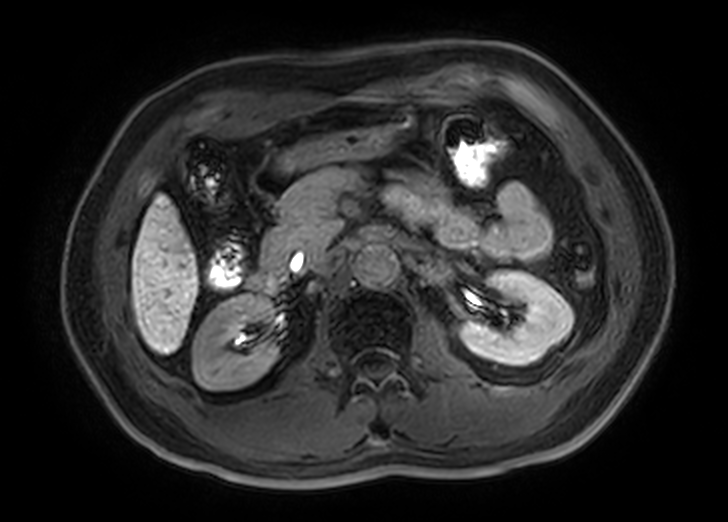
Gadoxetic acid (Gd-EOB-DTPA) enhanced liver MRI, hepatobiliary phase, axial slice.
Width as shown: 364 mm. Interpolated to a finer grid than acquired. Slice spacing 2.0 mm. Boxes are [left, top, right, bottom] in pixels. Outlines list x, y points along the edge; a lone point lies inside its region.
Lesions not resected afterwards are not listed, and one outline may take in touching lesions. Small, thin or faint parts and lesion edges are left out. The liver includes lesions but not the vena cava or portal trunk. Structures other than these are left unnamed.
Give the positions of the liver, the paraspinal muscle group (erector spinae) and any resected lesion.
Liver: [132, 196, 197, 353]. The right paraspinal muscle group (erector spinae) lies at [206, 392, 371, 459]. The left paraspinal muscle group (erector spinae) lies at [382, 382, 543, 445].
No lesion that was later resected is cut by this slice.